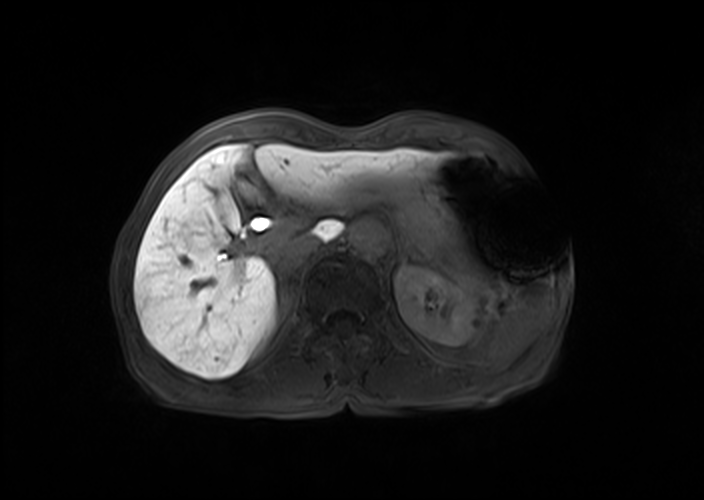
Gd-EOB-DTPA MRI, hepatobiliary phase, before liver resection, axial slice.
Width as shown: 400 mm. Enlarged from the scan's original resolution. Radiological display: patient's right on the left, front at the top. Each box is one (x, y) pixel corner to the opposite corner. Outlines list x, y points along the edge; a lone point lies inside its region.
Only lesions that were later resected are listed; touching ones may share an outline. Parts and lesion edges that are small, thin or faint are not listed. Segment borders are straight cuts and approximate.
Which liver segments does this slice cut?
Segments I, III, IV, V and VI.
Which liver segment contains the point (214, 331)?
Segment VI (right posterior section, inferior).
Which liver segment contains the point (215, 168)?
Segment IV (left medial section).
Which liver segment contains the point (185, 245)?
Segment V (right anterior section, inferior).
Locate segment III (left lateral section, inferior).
Outline 268,142 293,144 314,152 423,148 457,150 459,155 434,163 409,177 370,177 350,183 329,199 306,201 276,191 258,171 254,150.